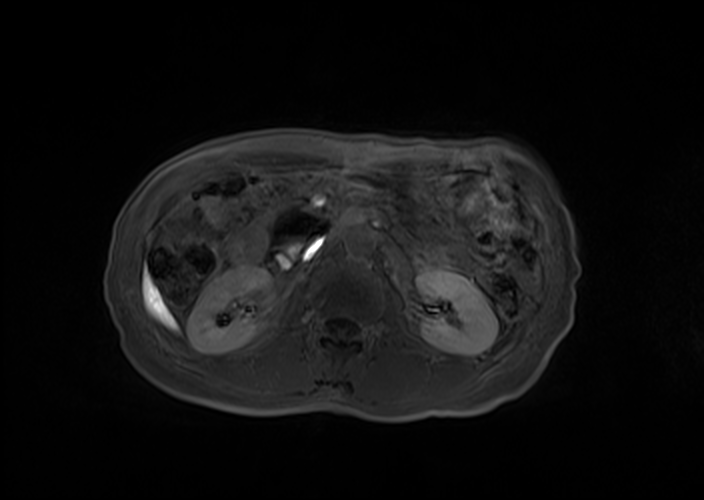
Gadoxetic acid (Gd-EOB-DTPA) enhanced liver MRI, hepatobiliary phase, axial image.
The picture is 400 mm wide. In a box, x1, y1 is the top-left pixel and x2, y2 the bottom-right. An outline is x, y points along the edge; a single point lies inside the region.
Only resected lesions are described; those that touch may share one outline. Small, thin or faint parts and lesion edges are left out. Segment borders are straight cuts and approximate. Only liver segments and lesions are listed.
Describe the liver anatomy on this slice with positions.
Segment VI: outline 158,296 161,296 161,301 165,304 167,311 177,322 175,327 166,327 151,311 146,309 146,306 144,305 144,298 157,298.
No lesion that was later resected is cut by this slice.